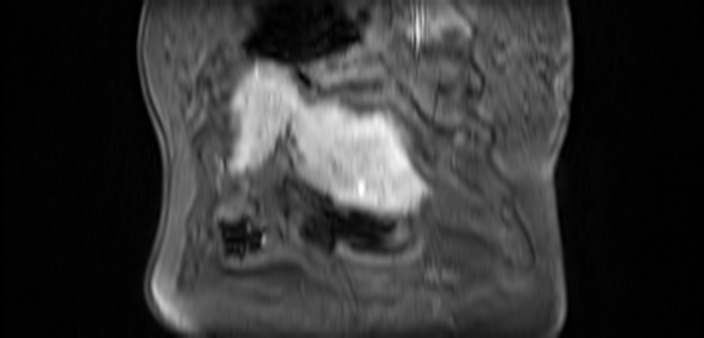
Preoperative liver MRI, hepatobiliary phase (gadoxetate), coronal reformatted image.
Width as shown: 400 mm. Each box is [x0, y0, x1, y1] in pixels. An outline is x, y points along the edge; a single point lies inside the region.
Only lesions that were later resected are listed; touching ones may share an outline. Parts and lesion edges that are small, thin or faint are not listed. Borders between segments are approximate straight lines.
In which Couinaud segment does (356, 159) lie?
Segment III.
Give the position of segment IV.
Outline 259,69 277,70 283,83 295,91 297,110 291,112 277,146 263,162 239,173 242,154 236,128 242,112 234,104 236,85 239,79 254,79.
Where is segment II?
Outline 317,100 344,100 345,104 347,106 362,106 363,109 362,110 300,110 301,106 314,106 316,104.
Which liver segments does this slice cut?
Segments II, III and IV.
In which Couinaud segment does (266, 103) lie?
Segment IV.